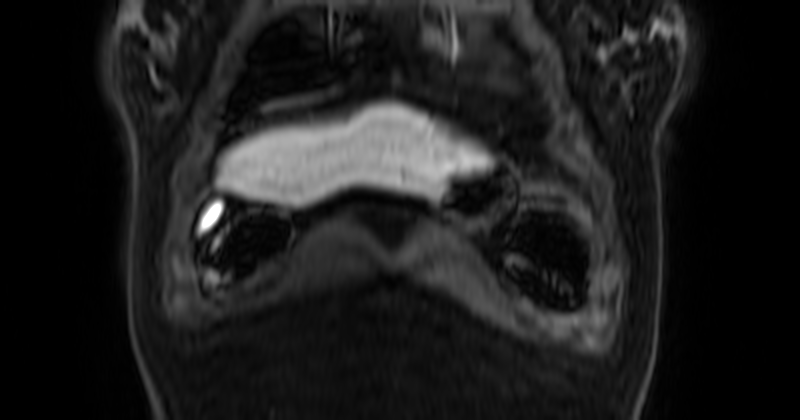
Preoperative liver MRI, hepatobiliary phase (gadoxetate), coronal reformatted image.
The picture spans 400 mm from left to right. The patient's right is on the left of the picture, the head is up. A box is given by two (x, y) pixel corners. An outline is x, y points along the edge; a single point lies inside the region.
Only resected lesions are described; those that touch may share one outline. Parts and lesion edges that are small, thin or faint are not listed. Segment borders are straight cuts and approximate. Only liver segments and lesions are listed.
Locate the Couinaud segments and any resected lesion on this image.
Segment 2 lies at (383, 125). Segment 3 lies at (423, 170). Segment 4: (265, 167).